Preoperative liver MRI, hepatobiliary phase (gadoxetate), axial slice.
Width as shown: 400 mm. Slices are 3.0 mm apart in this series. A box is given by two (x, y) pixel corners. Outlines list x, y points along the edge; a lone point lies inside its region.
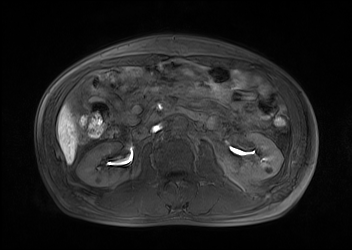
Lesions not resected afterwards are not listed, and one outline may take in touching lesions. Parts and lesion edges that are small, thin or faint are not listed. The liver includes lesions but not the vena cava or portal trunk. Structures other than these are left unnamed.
The liver lies at outline (64, 107) (67, 110) (69, 114) (71, 122) (73, 125) (73, 131) (75, 136) (74, 154) (71, 162) (67, 161) (65, 154) (63, 151) (63, 149) (59, 140) (59, 133) (58, 132) (59, 116) (61, 110). Right paraspinal musculature: (143, 205). The left paraspinal musculature is seen at (210, 201).
This slice passes through no resected lesion.